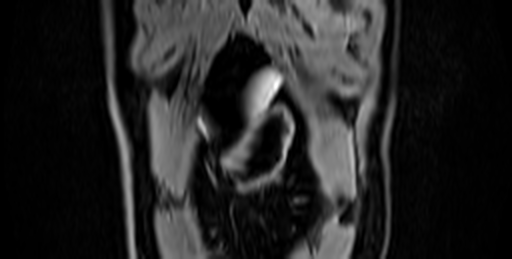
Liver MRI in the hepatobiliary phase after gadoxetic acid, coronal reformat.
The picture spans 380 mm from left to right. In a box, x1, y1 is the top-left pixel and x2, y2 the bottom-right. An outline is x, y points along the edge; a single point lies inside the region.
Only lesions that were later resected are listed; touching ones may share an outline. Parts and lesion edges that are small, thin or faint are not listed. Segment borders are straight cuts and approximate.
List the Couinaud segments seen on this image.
Segments II and III.
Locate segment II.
x1=258 y1=69 x2=277 y2=80.
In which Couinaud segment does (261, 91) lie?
Segment III.